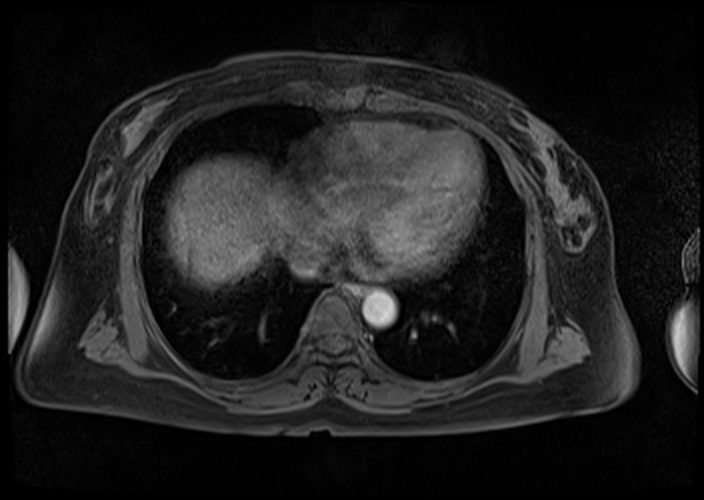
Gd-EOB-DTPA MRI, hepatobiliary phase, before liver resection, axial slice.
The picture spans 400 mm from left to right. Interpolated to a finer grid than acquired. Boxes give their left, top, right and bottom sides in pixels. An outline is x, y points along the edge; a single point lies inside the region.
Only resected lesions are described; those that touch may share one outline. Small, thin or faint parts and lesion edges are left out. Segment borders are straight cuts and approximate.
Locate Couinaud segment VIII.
Outline (212, 158) (231, 158) (269, 206) (267, 241) (261, 259) (243, 275) (221, 279) (188, 273) (176, 261) (168, 245) (170, 212) (188, 168).
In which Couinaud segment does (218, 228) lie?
Couinaud segment VIII.
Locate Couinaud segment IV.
Outline (232, 158) (249, 158) (257, 162) (269, 176) (271, 180) (271, 209).
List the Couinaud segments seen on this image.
Couinaud segments IV and VIII.